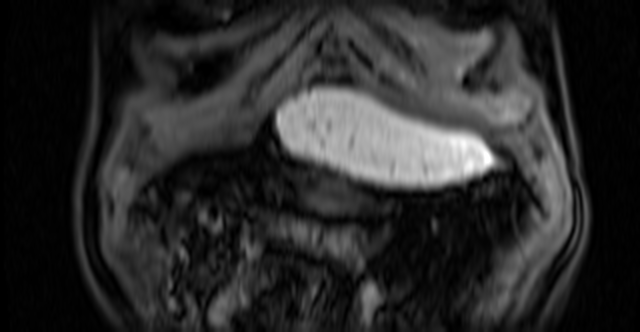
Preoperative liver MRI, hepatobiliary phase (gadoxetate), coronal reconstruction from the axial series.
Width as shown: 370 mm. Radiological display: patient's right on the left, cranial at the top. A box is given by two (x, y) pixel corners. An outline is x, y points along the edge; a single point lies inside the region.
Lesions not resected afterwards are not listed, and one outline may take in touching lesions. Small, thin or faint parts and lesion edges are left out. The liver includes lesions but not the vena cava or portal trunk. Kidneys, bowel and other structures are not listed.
The liver lies at outline (315, 88) (348, 88) (350, 93) (375, 99) (383, 109) (408, 119) (411, 125) (440, 130) (443, 135) (470, 135) (485, 146) (491, 164) (473, 175) (459, 175) (456, 181) (440, 181) (438, 186) (381, 186) (379, 181) (350, 175) (348, 170) (325, 165) (322, 160) (293, 155) (278, 133) (278, 110).
No resected lesion lies on this slice.